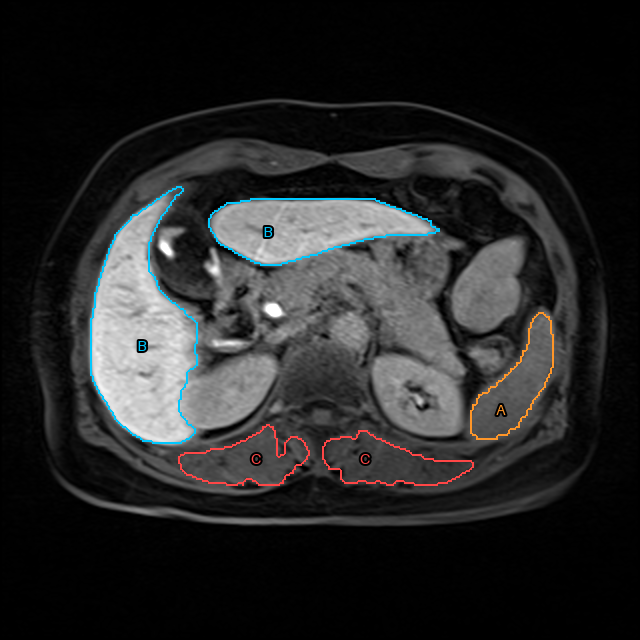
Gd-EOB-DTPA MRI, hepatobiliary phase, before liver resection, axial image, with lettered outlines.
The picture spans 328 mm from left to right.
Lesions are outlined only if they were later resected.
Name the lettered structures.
A: spleen
B: liver
C: back muscle group (paraspinal)